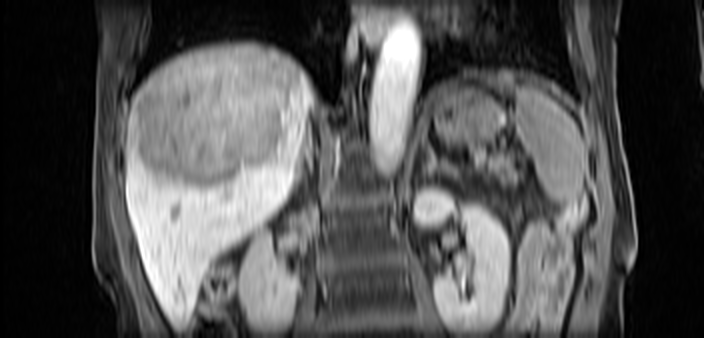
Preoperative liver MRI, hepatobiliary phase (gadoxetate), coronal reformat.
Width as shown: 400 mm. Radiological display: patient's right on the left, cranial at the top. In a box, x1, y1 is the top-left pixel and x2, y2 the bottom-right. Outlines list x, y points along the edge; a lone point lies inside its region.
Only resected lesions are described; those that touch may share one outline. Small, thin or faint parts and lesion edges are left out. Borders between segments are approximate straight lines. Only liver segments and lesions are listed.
{"Couinaud segment V": "outline 133,153 259,153 259,225 245,231 236,242 231,242 223,252 217,252 209,260 185,326 174,326 146,273 126,199 128,165", "Couinaud segment VI": "outline 260,153 295,154 291,183 285,199 264,221 260,221", "Couinaud segment VII": "outline 273,52 290,58 309,85 311,98 296,153 260,152 260,54", "Couinaud segment VIII": "outline 243,37 260,42 263,48 273,48 272,52 259,54 259,152 131,153 134,96 148,83 154,70 160,69 167,58 178,58 188,48 198,48 201,42 240,42", "focal liver lesion": "outline 201,42 260,42 288,58 303,85 289,96 293,109 281,112 283,141 269,162 241,168 228,184 208,189 161,179 144,162 130,130 134,96 144,93 142,85 154,70; in Couinaud segment VIII, partly also Couinaud segments V and VII; 102 mm across on this slice"}